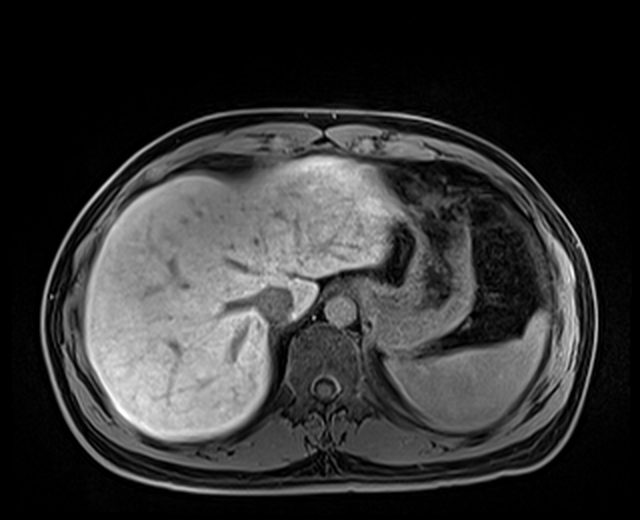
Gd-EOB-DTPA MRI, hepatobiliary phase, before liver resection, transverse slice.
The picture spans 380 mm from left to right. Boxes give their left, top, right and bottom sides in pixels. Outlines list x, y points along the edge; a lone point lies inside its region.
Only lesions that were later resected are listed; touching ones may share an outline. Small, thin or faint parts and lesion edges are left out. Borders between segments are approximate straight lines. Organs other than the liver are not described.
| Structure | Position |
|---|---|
| segment 1 | outline (284, 274) (309, 278) (317, 284) (317, 295) (313, 303) (297, 319) (290, 317) (292, 313) (292, 296) (290, 292) (272, 283) (278, 276) (283, 276) |
| segment 2 | outline (312, 156) (341, 158) (369, 166) (395, 198) (399, 213) (387, 226) (387, 247) (377, 263) (340, 269) (317, 279) (290, 275) (286, 271) (286, 250) (270, 170) (280, 164) |
| segment 4 | outline (266, 170) (269, 170) (273, 184) (287, 272) (278, 275) (271, 283) (136, 201) (142, 194) (180, 176) (243, 180) |
| segment 7 | outline (250, 306) (267, 326) (267, 385) (255, 409) (237, 425) (219, 433) (162, 437) (138, 427) (118, 411) (88, 355) (86, 336) |
| segment 8 | outline (134, 202) (207, 244) (228, 260) (259, 274) (269, 285) (251, 296) (253, 305) (249, 307) (86, 335) (86, 298) (94, 264) (108, 232) |
| hepatic lesion | outline (184, 278) (187, 278) (191, 282) (191, 285) (187, 289) (184, 289) (180, 285) (180, 282); in segment 8; longest diameter 7 mm here; hypointense to the surrounding liver |